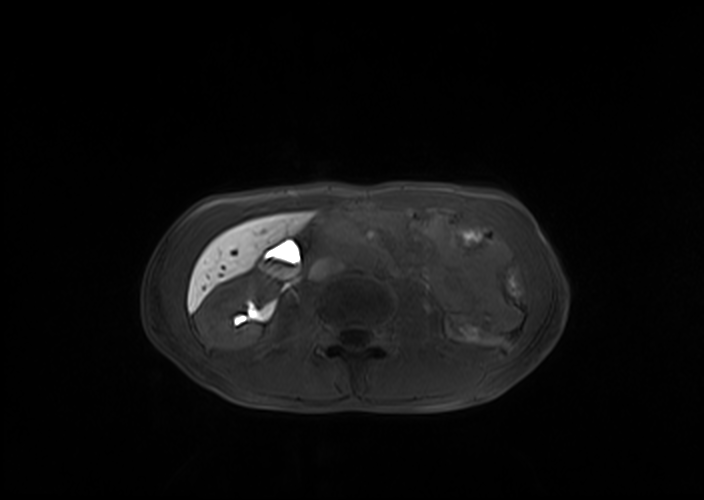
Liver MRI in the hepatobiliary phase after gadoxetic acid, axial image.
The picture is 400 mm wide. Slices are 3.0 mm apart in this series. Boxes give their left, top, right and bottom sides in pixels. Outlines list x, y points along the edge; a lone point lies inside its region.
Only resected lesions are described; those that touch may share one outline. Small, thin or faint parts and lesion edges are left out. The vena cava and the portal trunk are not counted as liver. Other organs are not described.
{"liver": "outline (304, 212) (315, 215) (299, 231) (280, 237) (279, 243) (266, 249) (251, 269) (214, 283) (197, 309) (188, 311) (192, 264) (222, 232) (252, 220)", "right paraspinal musculature": "(284, 375)", "left paraspinal musculature": "(425, 374)"}
No resected lesion lies on this slice.